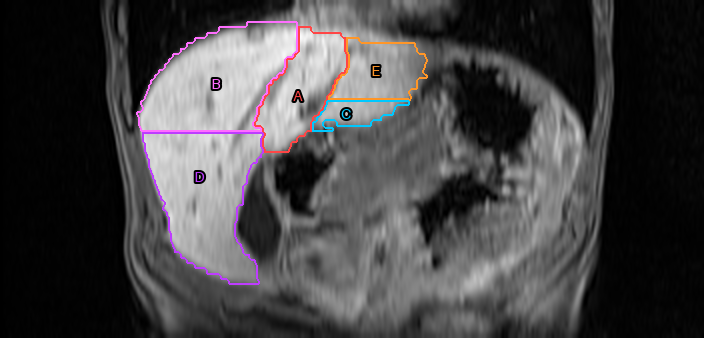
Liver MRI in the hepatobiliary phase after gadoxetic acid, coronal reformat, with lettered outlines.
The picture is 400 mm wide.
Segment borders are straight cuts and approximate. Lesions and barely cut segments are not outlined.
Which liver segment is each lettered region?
A: segment IV
B: segment VIII
C: segment III
D: segment V
E: segment II